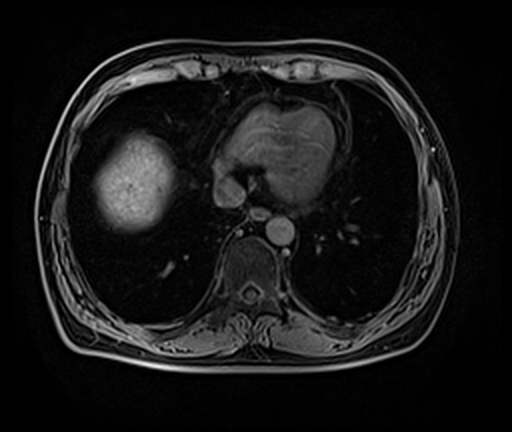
Liver MRI in the hepatobiliary phase after gadoxetic acid, axial slice.
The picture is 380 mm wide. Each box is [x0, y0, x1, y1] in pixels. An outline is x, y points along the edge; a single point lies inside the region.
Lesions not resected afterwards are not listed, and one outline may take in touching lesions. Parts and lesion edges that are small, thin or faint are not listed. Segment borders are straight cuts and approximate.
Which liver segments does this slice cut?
Couinaud segments IV and VIII.
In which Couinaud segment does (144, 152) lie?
Couinaud segment IV.
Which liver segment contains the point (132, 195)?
Couinaud segment VIII.